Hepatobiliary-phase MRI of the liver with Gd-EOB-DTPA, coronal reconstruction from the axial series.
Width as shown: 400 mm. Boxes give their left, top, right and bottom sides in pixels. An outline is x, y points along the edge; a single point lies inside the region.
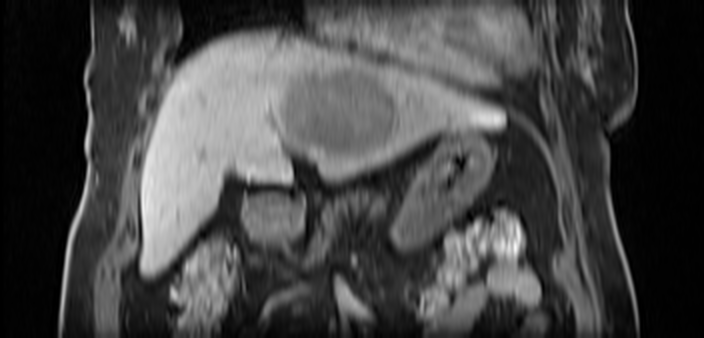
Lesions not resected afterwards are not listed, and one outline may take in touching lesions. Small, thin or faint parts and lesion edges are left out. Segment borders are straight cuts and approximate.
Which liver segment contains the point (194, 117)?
Segment VIII (right anterior section, superior).
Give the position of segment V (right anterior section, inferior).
Outline (146, 153) (241, 153) (241, 172) (225, 175) (217, 209) (206, 221) (199, 223) (195, 236) (187, 239) (187, 246) (179, 249) (169, 267) (156, 279) (147, 279) (144, 283) (140, 260) (144, 246) (142, 170).
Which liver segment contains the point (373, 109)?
Segment II (left lateral section, superior).
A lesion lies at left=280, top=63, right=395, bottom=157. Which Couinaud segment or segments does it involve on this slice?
Segment II with extension into segment IV.
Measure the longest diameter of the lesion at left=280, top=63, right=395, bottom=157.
About 67 mm.
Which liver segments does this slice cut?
Segments II, III, IV, V and VIII.
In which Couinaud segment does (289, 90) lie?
Segment IV (left medial section).